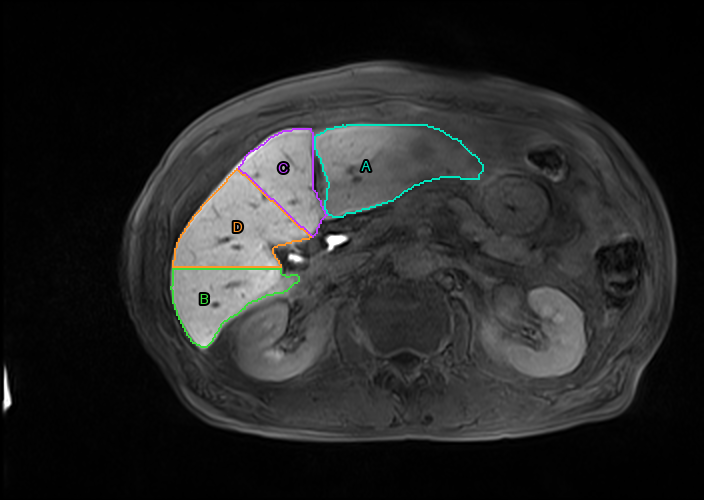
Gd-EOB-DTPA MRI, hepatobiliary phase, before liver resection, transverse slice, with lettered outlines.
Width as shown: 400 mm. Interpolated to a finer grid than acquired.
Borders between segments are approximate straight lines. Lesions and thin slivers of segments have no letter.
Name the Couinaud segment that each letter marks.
A: segment 3
B: segment 6
C: segment 4
D: segment 5